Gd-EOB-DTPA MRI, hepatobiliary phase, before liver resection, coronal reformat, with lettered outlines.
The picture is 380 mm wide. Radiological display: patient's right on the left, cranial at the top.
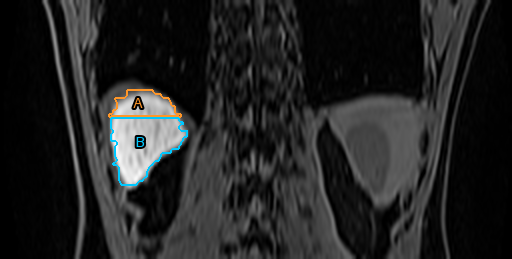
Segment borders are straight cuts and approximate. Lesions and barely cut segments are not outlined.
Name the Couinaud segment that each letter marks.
A: S7
B: S6